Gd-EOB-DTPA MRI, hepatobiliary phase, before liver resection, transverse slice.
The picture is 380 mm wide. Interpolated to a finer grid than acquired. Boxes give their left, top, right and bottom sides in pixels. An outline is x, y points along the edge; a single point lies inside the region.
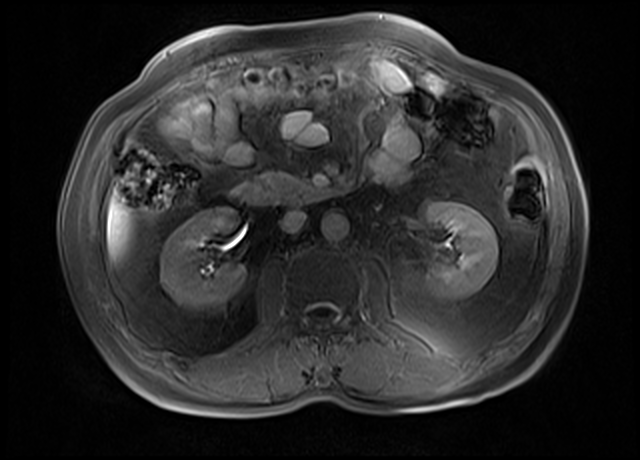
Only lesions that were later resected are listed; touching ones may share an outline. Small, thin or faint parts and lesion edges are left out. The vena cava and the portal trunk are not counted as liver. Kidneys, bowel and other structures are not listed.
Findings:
- Liver: left=108, top=192, right=129, bottom=255
- Right paraspinal muscle group (erector spinae): left=184, top=342, right=313, bottom=397
- Left paraspinal muscle group (erector spinae): left=330, top=338, right=461, bottom=395